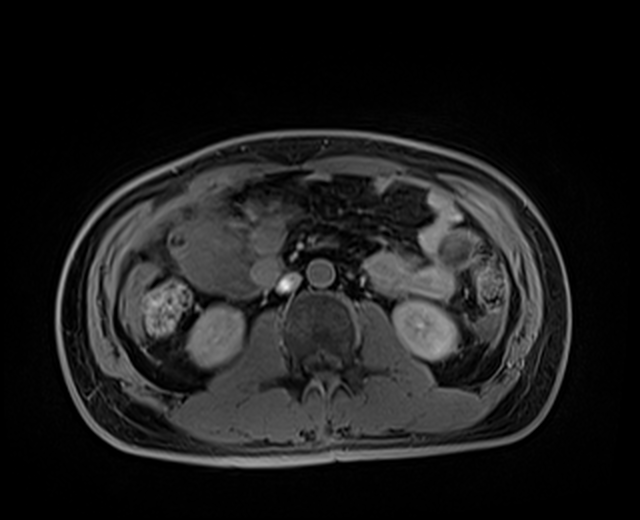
Gadoxetic acid (Gd-EOB-DTPA) enhanced liver MRI, hepatobiliary phase, axial image.
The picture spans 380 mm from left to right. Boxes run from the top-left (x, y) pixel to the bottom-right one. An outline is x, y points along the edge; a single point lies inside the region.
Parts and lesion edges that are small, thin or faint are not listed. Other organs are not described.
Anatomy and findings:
- Right paraspinal muscle group (erector spinae): (172, 390) to (317, 445)
- Left paraspinal muscle group (erector spinae): (334, 378) to (485, 435)